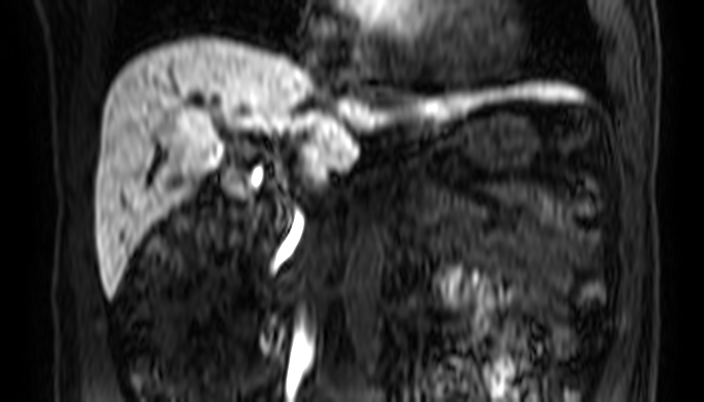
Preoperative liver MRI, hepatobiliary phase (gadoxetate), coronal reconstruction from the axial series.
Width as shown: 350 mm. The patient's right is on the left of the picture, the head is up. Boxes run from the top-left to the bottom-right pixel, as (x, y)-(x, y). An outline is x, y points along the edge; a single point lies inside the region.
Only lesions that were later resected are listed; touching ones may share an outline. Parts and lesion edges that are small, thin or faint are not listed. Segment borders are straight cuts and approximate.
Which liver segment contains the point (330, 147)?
Segment I (caudate lobe).
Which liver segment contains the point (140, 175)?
Segment V (right anterior section, inferior).
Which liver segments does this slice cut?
Segments I, II, V and VIII.
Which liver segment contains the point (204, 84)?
Segment VIII (right anterior section, superior).